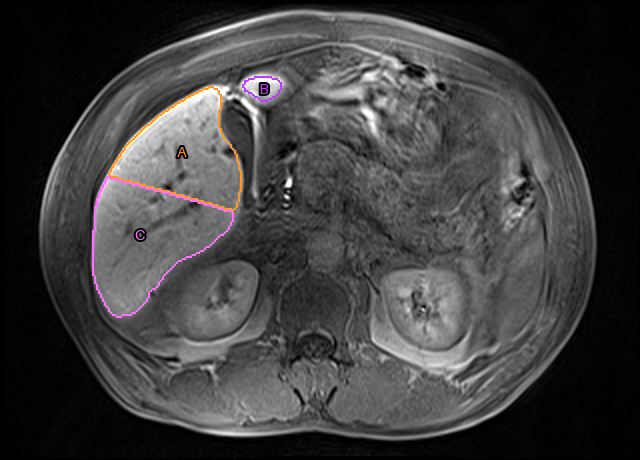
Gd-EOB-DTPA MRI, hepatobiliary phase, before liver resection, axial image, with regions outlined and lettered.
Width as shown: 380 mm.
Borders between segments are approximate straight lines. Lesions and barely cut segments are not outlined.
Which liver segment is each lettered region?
A: segment V (right anterior section, inferior)
B: segment IV (left medial section)
C: segment VI (right posterior section, inferior)